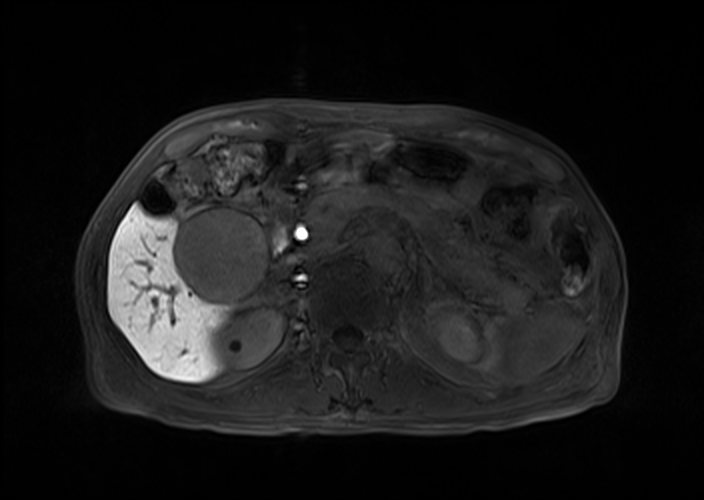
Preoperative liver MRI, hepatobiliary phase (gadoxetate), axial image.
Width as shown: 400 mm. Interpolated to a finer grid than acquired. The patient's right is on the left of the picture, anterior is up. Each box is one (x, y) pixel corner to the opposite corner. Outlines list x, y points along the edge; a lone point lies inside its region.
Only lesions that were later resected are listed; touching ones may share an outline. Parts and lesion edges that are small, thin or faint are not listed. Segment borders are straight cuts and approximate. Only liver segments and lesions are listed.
Segment V occupies outline 132,204 139,204 150,218 173,220 178,228 192,214 210,206 229,206 251,214 267,236 269,275 263,283 110,283 108,268 112,240. Segment VI occupies outline 110,284 263,285 253,295 230,305 213,330 209,345 217,362 217,373 207,381 188,383 168,379 144,363 110,315. The lesion lies at outline 210,206 229,206 251,214 261,224 269,244 269,275 261,287 243,301 227,307 216,307 196,297 182,283 172,259 172,238 176,230 192,214, in segment V with extension into segment VI, measuring 59 mm on this slice, hypointense relative to the liver.